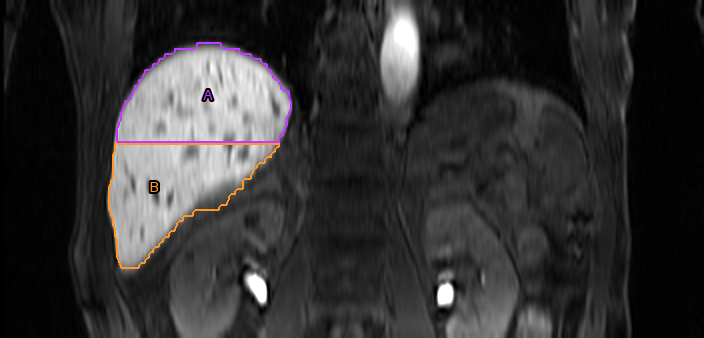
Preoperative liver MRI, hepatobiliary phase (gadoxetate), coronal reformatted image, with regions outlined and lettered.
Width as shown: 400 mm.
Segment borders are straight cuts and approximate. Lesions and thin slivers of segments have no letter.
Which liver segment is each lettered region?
A: Couinaud segment VII
B: Couinaud segment VI